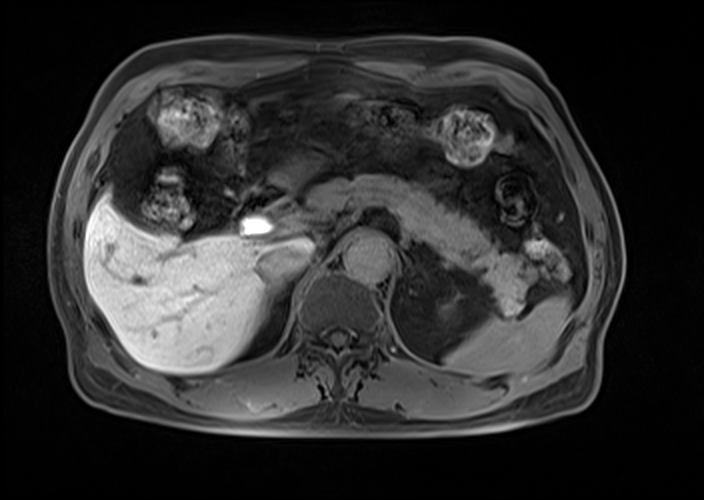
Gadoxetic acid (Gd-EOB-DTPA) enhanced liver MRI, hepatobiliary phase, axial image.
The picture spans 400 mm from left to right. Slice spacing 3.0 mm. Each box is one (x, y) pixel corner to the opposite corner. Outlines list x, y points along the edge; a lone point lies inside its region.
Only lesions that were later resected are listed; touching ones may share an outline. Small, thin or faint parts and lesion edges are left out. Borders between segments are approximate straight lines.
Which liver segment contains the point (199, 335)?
Couinaud segment VI.
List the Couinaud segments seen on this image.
Couinaud segments V and VI.
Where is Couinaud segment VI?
Outline 252,288 267,290 263,321 245,349 211,373 170,375 144,367 126,353 102,311.
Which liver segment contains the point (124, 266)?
Couinaud segment V.